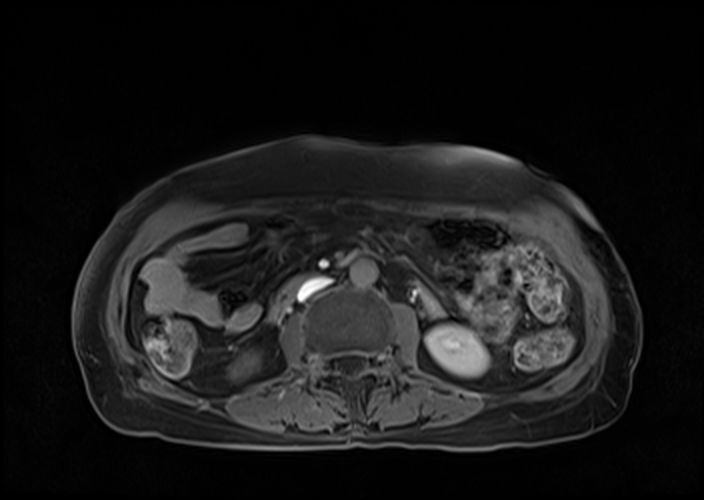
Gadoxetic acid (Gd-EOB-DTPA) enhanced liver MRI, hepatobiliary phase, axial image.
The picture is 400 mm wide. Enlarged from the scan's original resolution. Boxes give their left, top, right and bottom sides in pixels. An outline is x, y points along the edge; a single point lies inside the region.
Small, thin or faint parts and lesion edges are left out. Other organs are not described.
{"right back muscle group (paraspinal)": "outline (288, 390) (299, 390) (308, 396) (314, 392) (335, 394) (345, 408) (341, 421) (331, 429) (315, 431) (302, 429) (293, 421) (282, 423) (281, 429) (268, 429) (244, 423) (228, 409) (236, 400) (269, 398)", "left back muscle group (paraspinal)": "outline (378, 388) (387, 388) (392, 398) (412, 388) (425, 388) (442, 396) (469, 396) (477, 405) (473, 413) (451, 423) (432, 423) (427, 415) (420, 415) (407, 423) (382, 425) (368, 413) (370, 398)"}